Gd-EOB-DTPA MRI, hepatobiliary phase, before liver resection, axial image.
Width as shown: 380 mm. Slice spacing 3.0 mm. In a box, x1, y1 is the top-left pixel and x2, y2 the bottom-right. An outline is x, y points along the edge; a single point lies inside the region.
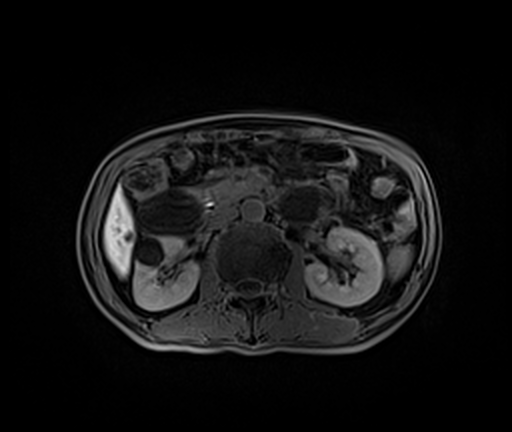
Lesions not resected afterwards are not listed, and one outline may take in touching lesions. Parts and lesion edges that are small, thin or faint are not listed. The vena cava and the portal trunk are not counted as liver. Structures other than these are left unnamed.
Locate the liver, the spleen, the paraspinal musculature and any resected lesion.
The liver occupies x1=106 y1=180 x2=133 y2=279. Spleen: x1=390 y1=248 x2=411 y2=275. Right paraspinal musculature: x1=152 y1=290 x2=247 y2=339. The left paraspinal musculature is seen at x1=260 y1=298 x2=361 y2=339.
No resected lesion lies on this slice.